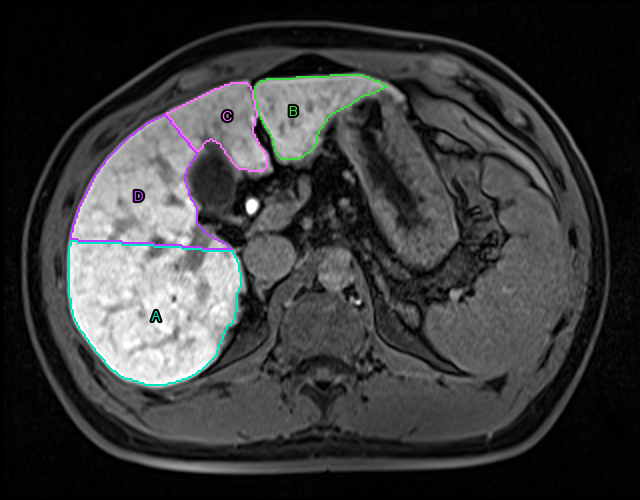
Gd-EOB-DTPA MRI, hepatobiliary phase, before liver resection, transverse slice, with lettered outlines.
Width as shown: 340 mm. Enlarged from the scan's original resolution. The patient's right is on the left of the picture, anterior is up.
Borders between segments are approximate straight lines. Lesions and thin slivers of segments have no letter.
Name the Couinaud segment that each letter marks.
A: S6
B: S3
C: S4
D: S5